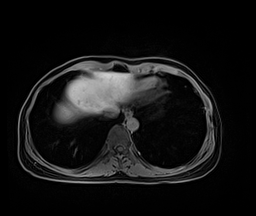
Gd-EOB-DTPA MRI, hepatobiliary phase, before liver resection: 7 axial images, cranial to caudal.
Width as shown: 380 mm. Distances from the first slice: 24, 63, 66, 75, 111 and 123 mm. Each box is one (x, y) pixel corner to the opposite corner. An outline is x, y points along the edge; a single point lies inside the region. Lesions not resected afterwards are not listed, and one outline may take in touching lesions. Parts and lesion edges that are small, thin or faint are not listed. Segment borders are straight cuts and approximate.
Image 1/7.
Shows segments II, IV and VIII.
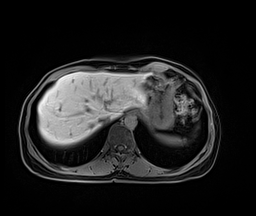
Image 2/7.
Shows segments I, II, IV, VII and VIII.
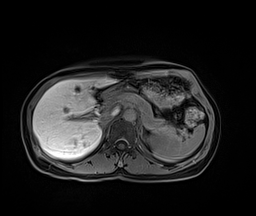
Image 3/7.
Shows segments III, IV, V and VI. Liver lesion at (74, 85) to (80, 92), lying in segment IV, measuring 13 mm on this slice, hypointense relative to the liver.
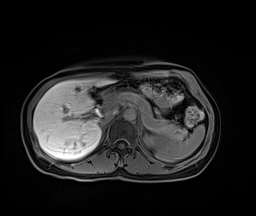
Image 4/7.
Shows segments III, IV, V and VI. Liver lesion at (74, 86) to (82, 92), lying in segment IV, longest diameter 13 mm here, darker than the surrounding parenchyma.
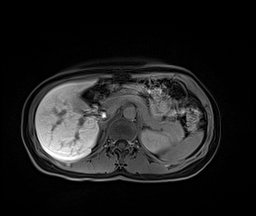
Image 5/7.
Shows segments IV, V and VI.
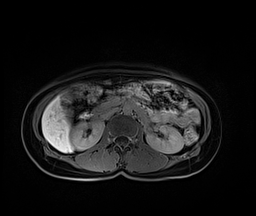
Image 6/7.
Shows the liver.
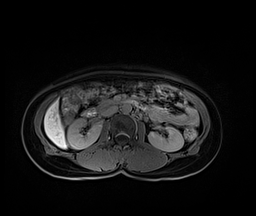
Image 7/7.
Shows the liver.
Overall: liver lesion in segment IV, up to 13 mm across; later resected. Histology of the resected specimen: hepatic angiomyolipoma.